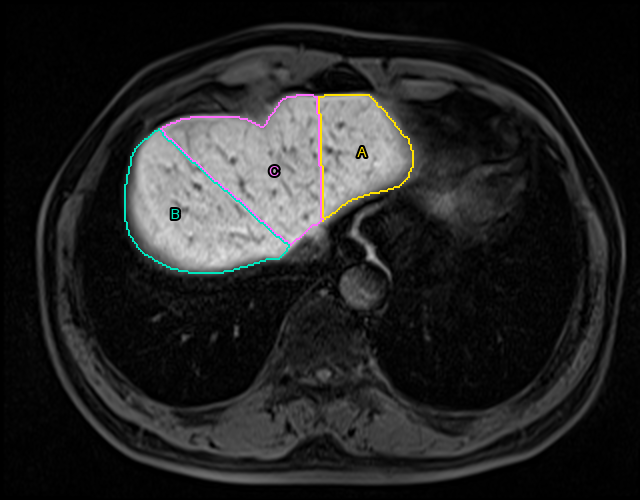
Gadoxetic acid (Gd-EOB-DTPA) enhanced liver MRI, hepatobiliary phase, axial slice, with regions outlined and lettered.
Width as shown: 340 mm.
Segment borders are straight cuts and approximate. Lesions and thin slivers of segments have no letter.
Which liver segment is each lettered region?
A: segment II
B: segment VIII
C: segment IV